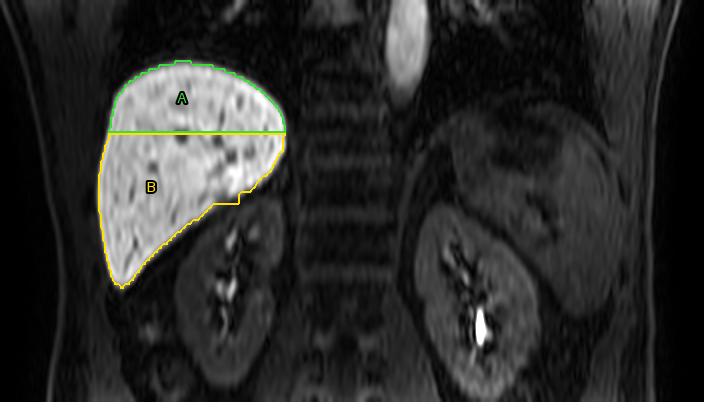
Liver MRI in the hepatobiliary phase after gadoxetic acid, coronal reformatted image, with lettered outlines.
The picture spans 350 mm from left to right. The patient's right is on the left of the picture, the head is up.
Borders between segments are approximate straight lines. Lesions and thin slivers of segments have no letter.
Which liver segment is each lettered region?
A: segment VII (right posterior section, superior)
B: segment VI (right posterior section, inferior)